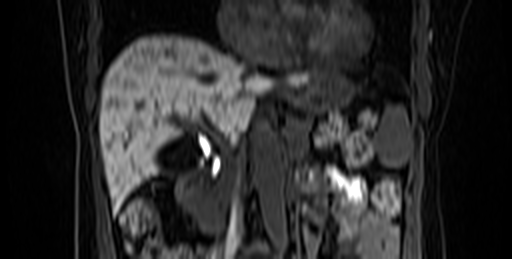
Gd-EOB-DTPA MRI, hepatobiliary phase, before liver resection, coronal reformat.
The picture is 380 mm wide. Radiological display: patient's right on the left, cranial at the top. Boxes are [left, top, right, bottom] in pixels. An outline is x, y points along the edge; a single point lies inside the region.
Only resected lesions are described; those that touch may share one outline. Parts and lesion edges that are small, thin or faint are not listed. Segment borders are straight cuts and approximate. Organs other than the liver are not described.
Anatomy and findings:
- Segment 1: outline 241,90 246,90 251,95 253,109 245,130 233,143 223,131 218,130 212,116 222,103 238,95
- Segment 2: outline 236,66 241,66 242,82 255,74 260,74 263,78 269,79 269,89 265,89 262,94 256,94 254,98 246,89 241,89 238,94 228,98
- Segment 4: outline 213,49 216,53 222,53 225,58 231,58 235,62 235,68 231,75 231,85 227,91 227,101 222,102 210,118 206,108 210,97 208,75 212,68 210,58
- Segment 5: outline 100,119 168,119 179,128 178,135 166,139 157,149 153,157 157,165 155,175 146,176 144,180 135,184 116,209 102,155
- Segment 8: outline 149,33 180,33 183,37 194,37 197,41 204,41 209,46 211,68 207,75 207,114 201,114 199,118 100,118 102,87 112,62 133,41 138,41
No lesion that was later resected is cut by this slice.